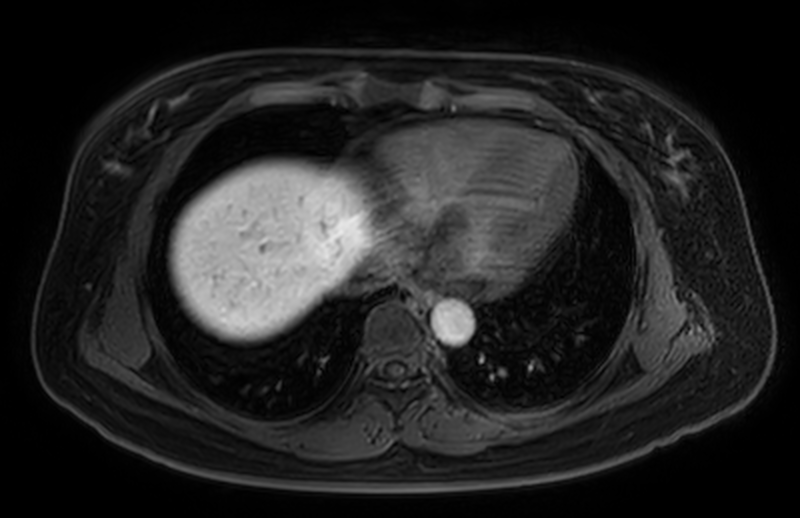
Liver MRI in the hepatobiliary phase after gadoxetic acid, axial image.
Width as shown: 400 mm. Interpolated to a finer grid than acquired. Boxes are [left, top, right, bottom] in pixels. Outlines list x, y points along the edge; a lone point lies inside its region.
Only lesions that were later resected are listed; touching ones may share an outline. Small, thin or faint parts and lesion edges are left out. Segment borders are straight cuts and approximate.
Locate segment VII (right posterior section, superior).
Outline 300,302 309,302 309,305 283,327 261,337 250,337 249,339 226,337 208,327 200,319 204,316 232,310 283,306.
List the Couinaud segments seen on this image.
Segments IV, VII and VIII.
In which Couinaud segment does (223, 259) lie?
Segment VIII (right anterior section, superior).
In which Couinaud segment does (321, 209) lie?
Segment IV (left medial section).